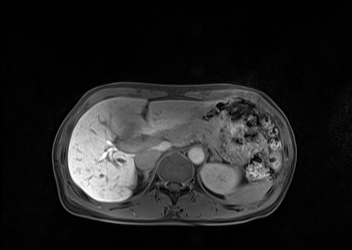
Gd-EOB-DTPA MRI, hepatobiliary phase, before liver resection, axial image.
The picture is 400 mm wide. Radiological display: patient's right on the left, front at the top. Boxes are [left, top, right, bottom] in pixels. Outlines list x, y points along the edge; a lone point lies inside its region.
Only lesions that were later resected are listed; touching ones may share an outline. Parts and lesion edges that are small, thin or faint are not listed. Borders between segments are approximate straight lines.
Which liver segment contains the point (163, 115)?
S3.
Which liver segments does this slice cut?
S1, S3, S4, S5 and S6.
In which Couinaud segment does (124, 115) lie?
S4.
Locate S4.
Outline 121,97 146,100 141,111 141,115 142,118 149,124 150,134 139,136 128,133 125,137 119,137 94,107 96,103 111,98.
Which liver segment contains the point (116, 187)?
S6.